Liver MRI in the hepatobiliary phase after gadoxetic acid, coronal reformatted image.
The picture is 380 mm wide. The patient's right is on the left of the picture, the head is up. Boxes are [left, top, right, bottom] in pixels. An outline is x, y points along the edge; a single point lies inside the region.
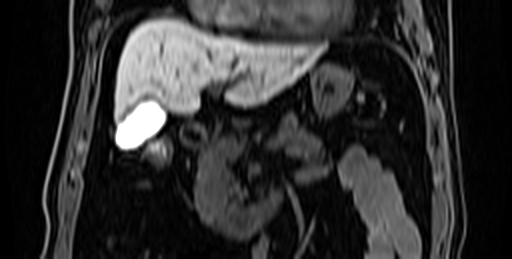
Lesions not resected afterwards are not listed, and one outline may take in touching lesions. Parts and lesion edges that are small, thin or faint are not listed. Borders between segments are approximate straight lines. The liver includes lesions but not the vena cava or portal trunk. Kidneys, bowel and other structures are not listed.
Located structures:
- Liver: [112, 16, 327, 116]